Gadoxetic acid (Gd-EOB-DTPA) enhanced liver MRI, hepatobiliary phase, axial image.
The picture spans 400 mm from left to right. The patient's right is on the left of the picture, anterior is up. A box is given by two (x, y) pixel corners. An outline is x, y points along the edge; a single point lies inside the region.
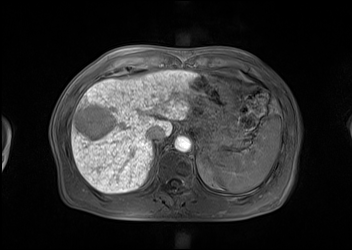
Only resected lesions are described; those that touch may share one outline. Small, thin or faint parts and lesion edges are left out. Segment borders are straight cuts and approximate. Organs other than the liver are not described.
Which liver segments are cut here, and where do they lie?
Segment 1 is seen at outline (153, 118) (159, 119) (160, 120) (166, 120) (168, 122) (170, 122) (172, 126) (170, 133) (167, 135) (163, 129) (159, 126) (150, 125) (150, 120). Segment 2: outline (166, 70) (189, 71) (195, 72) (198, 75) (198, 77) (189, 82) (191, 94) (187, 100) (187, 111) (185, 116) (181, 119) (167, 119) (157, 113) (151, 74). Segment 4 is seen at outline (148, 74) (150, 74) (151, 77) (156, 110) (156, 113) (150, 119) (146, 118) (94, 86) (95, 84) (108, 79) (123, 80). Segment 7: outline (141, 135) (145, 135) (145, 137) (150, 143) (151, 159) (145, 178) (136, 188) (122, 192) (104, 192) (93, 186) (80, 172) (75, 160) (76, 159). Segment 8 is seen at outline (93, 86) (149, 120) (150, 126) (144, 134) (131, 137) (75, 159) (71, 143) (72, 124) (78, 106) (85, 96) (86, 92). The hepatic lesion occupies (74, 104)-(116, 140), in segment 8, 49 mm across on this slice, darker than the surrounding parenchyma.